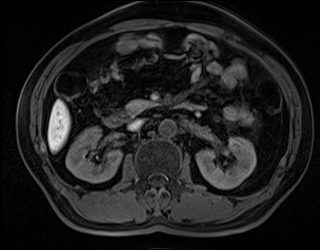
Hepatobiliary-phase MRI of the liver with Gd-EOB-DTPA, axial image.
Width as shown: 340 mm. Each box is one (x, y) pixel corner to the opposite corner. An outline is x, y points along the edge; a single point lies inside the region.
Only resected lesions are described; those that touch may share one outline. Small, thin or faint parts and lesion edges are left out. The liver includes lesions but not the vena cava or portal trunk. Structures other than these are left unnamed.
Liver: outline 57,99 61,99 67,108 70,116 70,132 62,147 55,154 53,154 48,141 48,129 51,112. The right paraspinal muscle group (erector spinae) lies at outline 134,189 142,199 148,195 155,199 154,204 146,211 147,217 140,222 133,218 101,221 91,218 79,205 81,198 88,193 127,193. The left paraspinal muscle group (erector spinae) lies at outline 185,190 191,193 199,191 203,196 213,195 226,198 231,202 235,211 226,218 211,221 196,221 189,217 176,221 172,216 172,209 163,205 163,198 170,195 179,202 181,194.
No lesion that was later resected is cut by this slice.